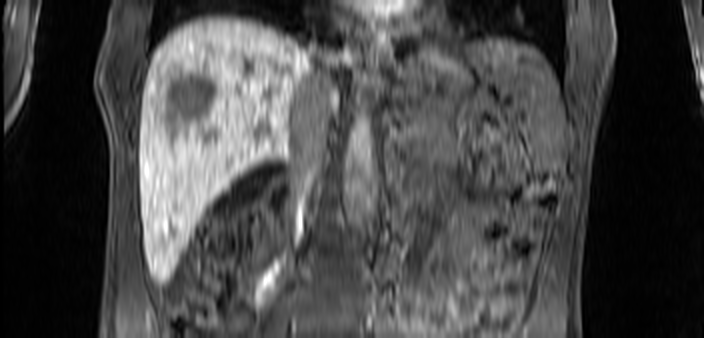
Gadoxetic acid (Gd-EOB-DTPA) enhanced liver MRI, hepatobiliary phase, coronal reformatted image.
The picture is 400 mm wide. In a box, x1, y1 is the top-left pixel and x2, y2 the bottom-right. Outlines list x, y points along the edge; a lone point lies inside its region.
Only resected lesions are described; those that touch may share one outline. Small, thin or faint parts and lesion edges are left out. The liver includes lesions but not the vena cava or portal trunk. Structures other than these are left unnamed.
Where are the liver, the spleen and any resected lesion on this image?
The liver occupies x1=140 y1=16 x2=307 y2=284. The spleen is seen at x1=516 y1=63 x2=561 y2=163. The focal liver lesion lies at x1=158 y1=69 x2=217 y2=126, longest diameter 41 mm here, darker than the surrounding parenchyma.